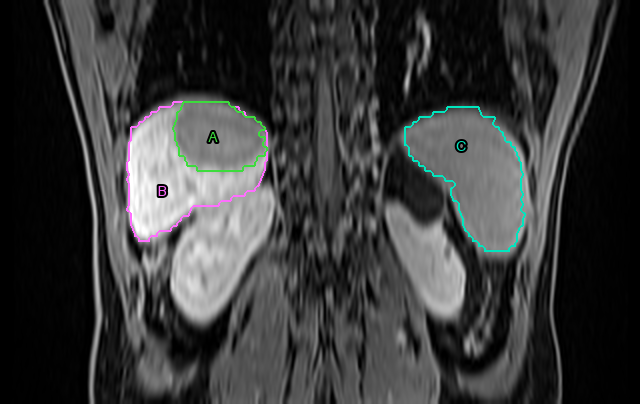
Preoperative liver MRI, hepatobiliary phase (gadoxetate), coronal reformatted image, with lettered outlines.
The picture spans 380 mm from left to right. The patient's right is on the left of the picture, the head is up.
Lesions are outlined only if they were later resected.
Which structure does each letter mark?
A: liver lesion (later resected)
B: liver
C: spleen